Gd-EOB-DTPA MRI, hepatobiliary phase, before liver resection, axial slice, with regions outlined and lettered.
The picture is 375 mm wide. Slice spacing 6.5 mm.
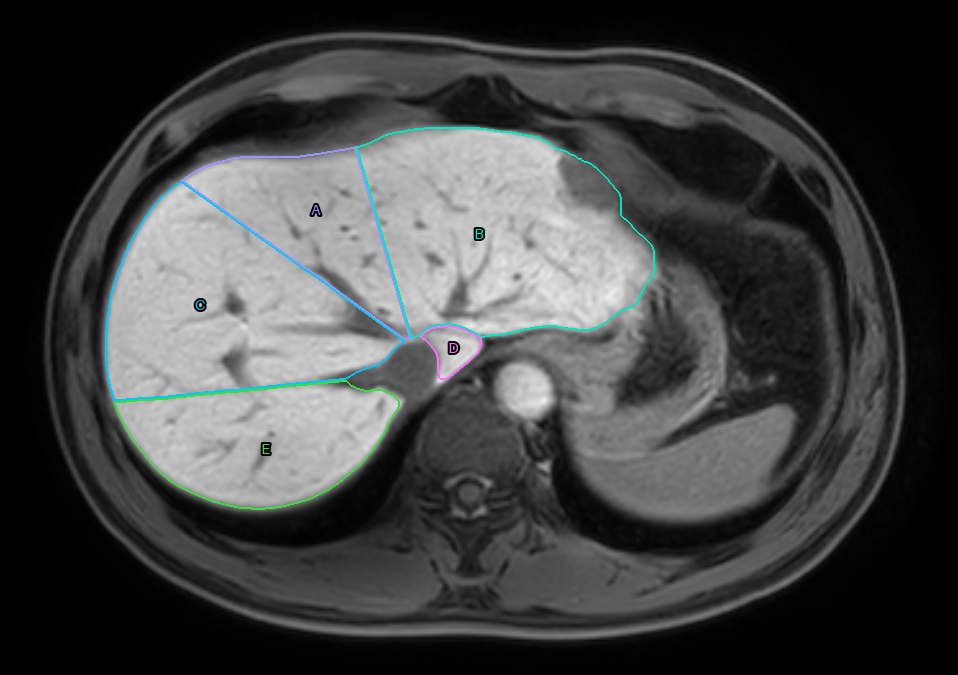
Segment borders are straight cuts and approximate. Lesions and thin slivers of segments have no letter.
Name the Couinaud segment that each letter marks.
A: segment IV (left medial section)
B: segment II (left lateral section, superior)
C: segment VIII (right anterior section, superior)
D: segment I (caudate lobe)
E: segment VII (right posterior section, superior)